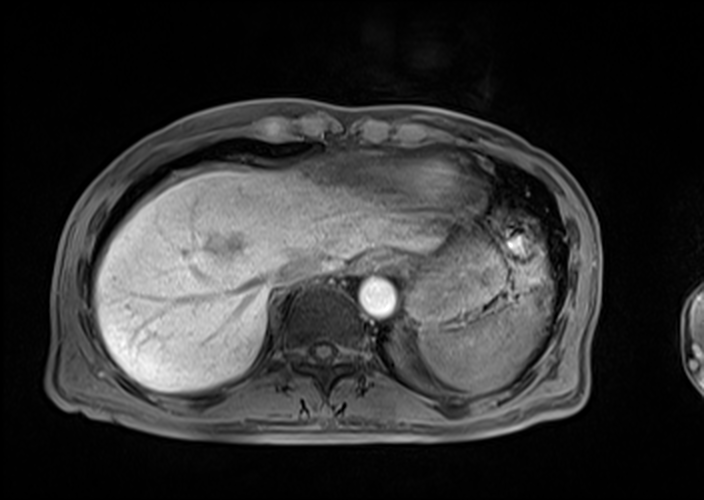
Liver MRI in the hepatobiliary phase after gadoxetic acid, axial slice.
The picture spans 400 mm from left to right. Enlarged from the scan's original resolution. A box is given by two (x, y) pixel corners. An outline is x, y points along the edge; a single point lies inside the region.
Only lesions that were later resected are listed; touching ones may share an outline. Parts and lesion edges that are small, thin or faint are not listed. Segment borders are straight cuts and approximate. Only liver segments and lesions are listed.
Segment II (left lateral section, superior) is seen at (346, 227). Segment IV (left medial section) lies at (279, 213). Segment VII (right posterior section, superior) lies at (210, 342). Segment VIII (right anterior section, superior) lies at (149, 271). The lesion occupies (204, 230)-(245, 259), in segment VIII with extension into segment IV, longest diameter 24 mm here, hypointense relative to the liver.